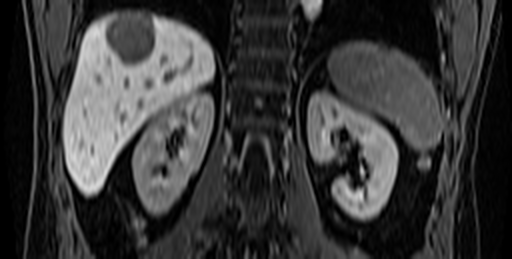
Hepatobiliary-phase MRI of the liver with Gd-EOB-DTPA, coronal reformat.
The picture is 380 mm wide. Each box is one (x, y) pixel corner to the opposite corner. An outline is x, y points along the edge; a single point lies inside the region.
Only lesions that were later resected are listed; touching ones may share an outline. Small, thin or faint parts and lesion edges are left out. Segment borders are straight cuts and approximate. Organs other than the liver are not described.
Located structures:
- Segment VI: outline 75,77 211,79 184,96 175,96 157,112 151,112 131,134 129,140 117,150 101,189 97,193 82,193 66,164 64,148 64,114
- Segment VII: (76, 8) to (213, 76)
- Lesion: (104, 8) to (157, 68); in segment VII; 46 mm across on this slice; darker than the surrounding parenchyma